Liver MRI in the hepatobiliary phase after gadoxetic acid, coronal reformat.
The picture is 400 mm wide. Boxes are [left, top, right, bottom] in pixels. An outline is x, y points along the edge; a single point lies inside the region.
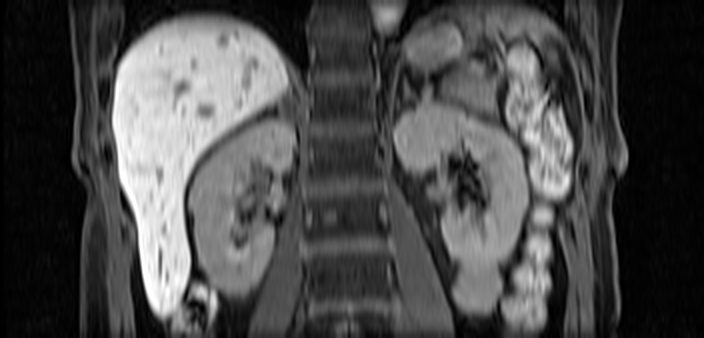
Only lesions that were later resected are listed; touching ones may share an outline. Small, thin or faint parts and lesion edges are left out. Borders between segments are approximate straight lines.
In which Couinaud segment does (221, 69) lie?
Segment VII.
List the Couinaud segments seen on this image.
Segments VI, VII and VIII.
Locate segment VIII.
Outline 161,21 165,22 163,77 173,80 173,88 151,89 148,110 112,110 118,64 132,43 152,32.